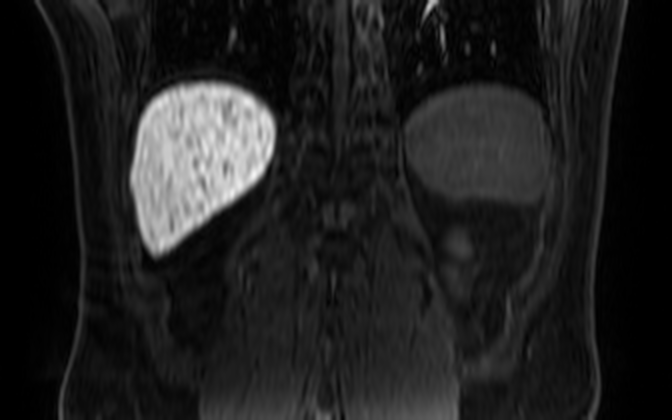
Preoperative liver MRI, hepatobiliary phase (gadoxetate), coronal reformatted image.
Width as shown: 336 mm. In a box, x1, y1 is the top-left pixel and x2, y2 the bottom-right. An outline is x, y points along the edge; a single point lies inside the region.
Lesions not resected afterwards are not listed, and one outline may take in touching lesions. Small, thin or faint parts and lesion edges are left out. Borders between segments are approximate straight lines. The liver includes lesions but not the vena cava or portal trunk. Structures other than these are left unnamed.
The liver is seen at x1=132 y1=80 x2=275 y2=251. The spleen is seen at x1=404 y1=84 x2=551 y2=203.
This slice passes through no resected lesion.